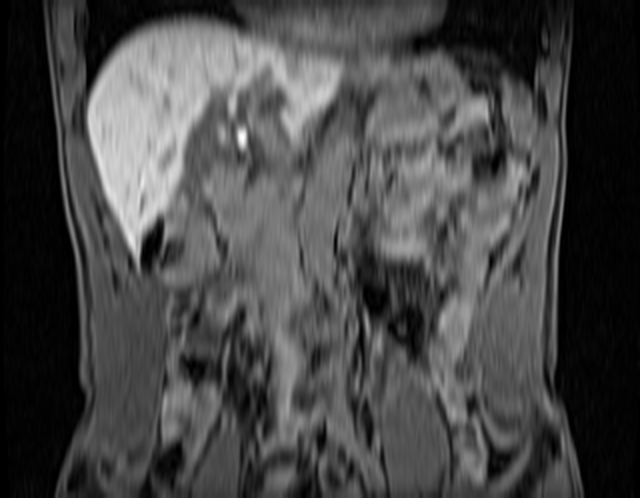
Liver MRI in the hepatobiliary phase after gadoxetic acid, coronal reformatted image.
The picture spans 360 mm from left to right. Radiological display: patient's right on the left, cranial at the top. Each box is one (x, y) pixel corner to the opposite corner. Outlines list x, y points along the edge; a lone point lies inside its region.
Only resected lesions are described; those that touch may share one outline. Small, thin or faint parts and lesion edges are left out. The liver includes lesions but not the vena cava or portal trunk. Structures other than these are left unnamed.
The liver is seen at outline 155,19 214,19 245,37 272,37 281,56 348,56 351,62 391,66 345,67 335,98 311,119 302,142 286,135 282,92 249,99 228,117 193,123 179,191 143,231 138,266 110,216 92,160 86,101 94,76 120,38 146,31. Spleen: outline 507,87 510,87 513,93 526,93 531,107 531,122 535,129 533,135 529,138 529,147 525,150 524,155 519,155 516,144 510,141 512,119 504,116 504,101 508,98.
This slice passes through no resected lesion.